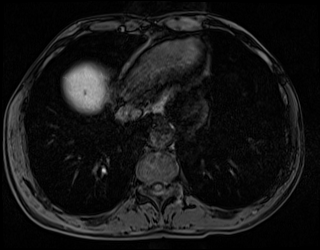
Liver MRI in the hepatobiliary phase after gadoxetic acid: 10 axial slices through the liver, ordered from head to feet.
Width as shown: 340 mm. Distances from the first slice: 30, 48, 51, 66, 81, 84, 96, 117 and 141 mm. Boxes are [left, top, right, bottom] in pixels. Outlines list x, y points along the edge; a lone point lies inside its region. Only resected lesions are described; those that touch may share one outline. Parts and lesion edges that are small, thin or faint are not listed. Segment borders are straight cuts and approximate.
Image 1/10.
Seen here: segments IV and VIII.
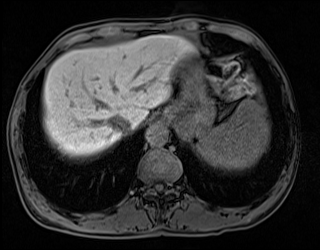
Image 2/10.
Seen here: segments I, II, IV, VII and VIII.
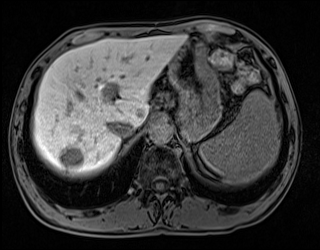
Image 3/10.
Seen here: segments I, II, IV, VII and VIII. Liver lesion 1 at [58, 144, 84, 173], lying in segment VII, longest diameter 32 mm here, darker than the surrounding parenchyma.
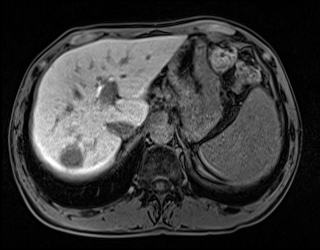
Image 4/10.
Seen here: segments I, II, IV, VII and VIII. Liver lesion 1 at [59, 141, 86, 170], located in segment VII, longest diameter 34 mm here, hypointense to the surrounding liver.
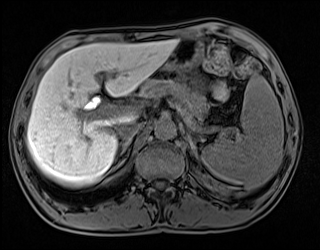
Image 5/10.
Seen here: segments I, III, IV, V and VI.
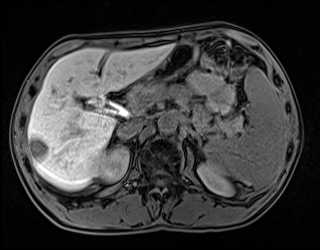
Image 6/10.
Seen here: segments III, IV, V and VI. Liver lesion 2 at [28, 136, 49, 162], in segment VI, 30 mm across on this slice, hypointense relative to the liver.
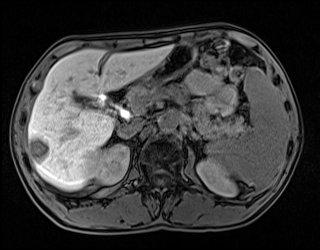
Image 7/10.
Seen here: segments III, IV, V and VI. Liver lesion 2 at [29, 134, 49, 164], in segment VI, measuring 33 mm on this slice, darker than the surrounding parenchyma.
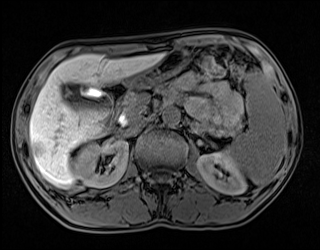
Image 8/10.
Seen here: segments III, IV, V and VI. Liver lesion 2 at [32, 140, 46, 158], in segment VI, 20 mm across on this slice, hypointense to the surrounding liver.
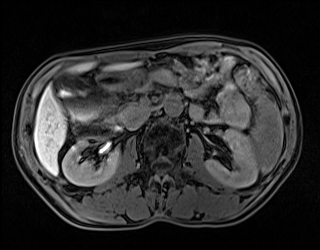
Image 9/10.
Seen here: the liver.
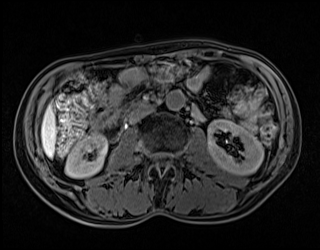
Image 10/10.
Seen here: the liver.
Impression: liver lesion 1 in segment VII, up to 34 mm across; liver lesion 2 in segment VI, up to 34 mm across; later resected. Histology of the resected specimen: hepatocellular carcinoma. Non-tumoral liver on pathology: fibrosis or cirrhosis.